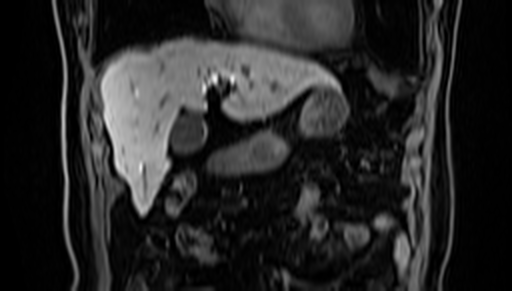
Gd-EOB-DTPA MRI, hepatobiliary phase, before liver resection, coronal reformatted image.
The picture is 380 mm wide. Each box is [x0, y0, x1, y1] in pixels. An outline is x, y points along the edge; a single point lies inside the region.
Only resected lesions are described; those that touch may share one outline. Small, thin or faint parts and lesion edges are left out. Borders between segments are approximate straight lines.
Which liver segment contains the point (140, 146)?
S5.
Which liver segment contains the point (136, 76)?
S8.
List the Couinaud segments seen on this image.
S2, S3, S4, S5 and S8.
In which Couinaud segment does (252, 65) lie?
S2.